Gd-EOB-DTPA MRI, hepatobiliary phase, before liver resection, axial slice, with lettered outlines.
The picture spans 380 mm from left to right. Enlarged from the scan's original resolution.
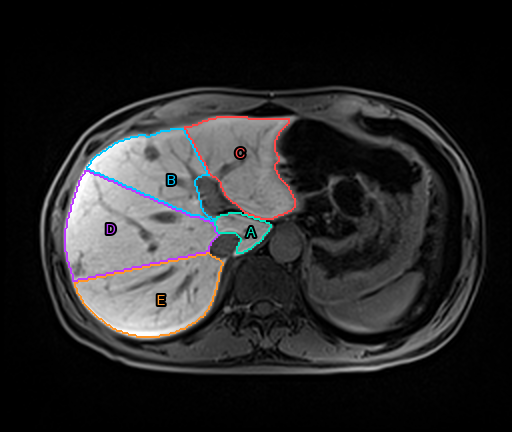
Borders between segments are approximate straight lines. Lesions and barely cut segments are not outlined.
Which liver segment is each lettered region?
A: segment I
B: segment IV
C: segment III
D: segment VIII
E: segment VII